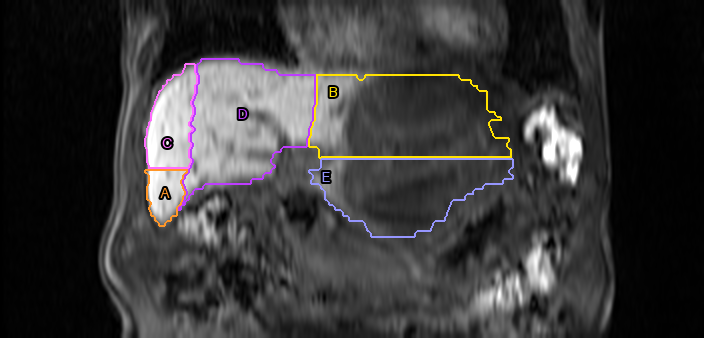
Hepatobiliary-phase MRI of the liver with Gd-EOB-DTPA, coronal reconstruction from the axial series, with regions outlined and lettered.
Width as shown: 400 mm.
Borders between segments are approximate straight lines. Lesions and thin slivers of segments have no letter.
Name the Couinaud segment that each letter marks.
A: segment V
B: segment II
C: segment VIII
D: segment IV
E: segment III